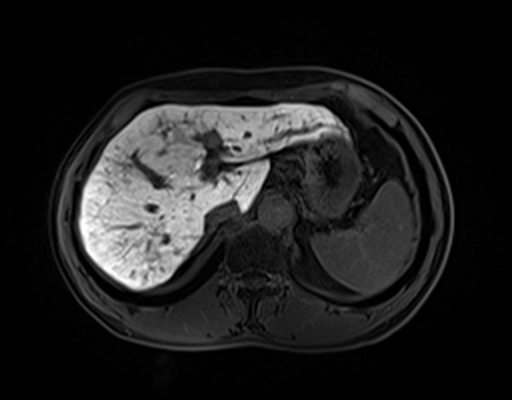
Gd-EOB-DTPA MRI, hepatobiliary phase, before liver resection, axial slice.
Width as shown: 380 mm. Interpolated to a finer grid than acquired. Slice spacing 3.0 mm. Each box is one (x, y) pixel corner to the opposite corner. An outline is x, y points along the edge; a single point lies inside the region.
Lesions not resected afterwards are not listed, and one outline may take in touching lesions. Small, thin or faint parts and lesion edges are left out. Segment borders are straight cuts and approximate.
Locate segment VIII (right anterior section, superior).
Outline 126,126 135,126 151,134 187,164 202,182 213,184 213,195 217,205 211,209 172,209 137,205 84,207 82,196 90,174 98,165 106,146.
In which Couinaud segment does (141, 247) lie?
Segment VII (right posterior section, superior).
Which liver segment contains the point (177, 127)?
Segment IV (left medial section).
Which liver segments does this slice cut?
Segments I, III, IV, VII and VIII.